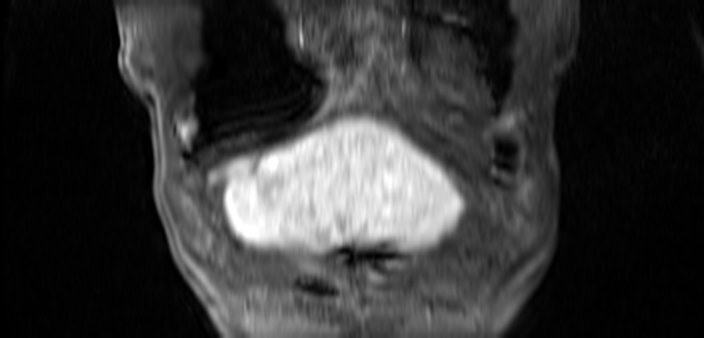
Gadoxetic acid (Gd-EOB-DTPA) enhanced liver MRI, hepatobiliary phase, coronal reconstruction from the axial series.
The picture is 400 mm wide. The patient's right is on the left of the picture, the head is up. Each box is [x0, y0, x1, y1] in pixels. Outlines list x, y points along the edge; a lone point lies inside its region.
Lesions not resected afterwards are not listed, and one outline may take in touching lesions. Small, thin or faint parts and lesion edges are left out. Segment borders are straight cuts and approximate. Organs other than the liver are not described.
Segment II (left lateral section, superior) lies at outline 333,116 372,116 381,127 396,127 399,132 408,132 407,141 413,143 415,152 312,152 310,132 317,127 336,127 338,122 332,120. Segment III (left lateral section, inferior) occupies outline 295,153 430,153 447,165 455,188 467,191 461,202 467,209 431,252 359,242 325,252 318,263 289,263 286,252 260,252 241,242 230,230 220,196 227,174 252,174 254,164. Segment IV (left medial section) is seen at outline 309,142 311,152 295,152 293,157 271,157 268,163 253,163 252,173 234,173 232,168 226,167 227,164 240,164 243,158 267,158 269,153 286,148 288,143.
No resected lesion lies on this slice.